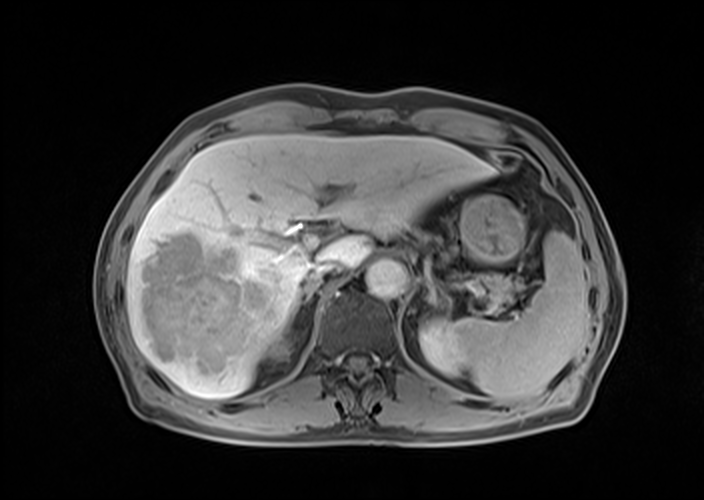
Gadoxetic acid (Gd-EOB-DTPA) enhanced liver MRI, hepatobiliary phase, axial image.
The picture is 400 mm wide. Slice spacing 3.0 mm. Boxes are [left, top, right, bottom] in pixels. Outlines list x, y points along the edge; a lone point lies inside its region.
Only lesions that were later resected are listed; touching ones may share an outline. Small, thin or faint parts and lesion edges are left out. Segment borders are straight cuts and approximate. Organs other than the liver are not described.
Segment I: (351, 251). Segment III lies at (387, 179). Segment IV: (285, 172). Segment V lies at (207, 242). Segment VI lies at (210, 354). The hepatic lesion is seen at [142, 230, 273, 375], in segments V and VI, 85 mm across on this slice.